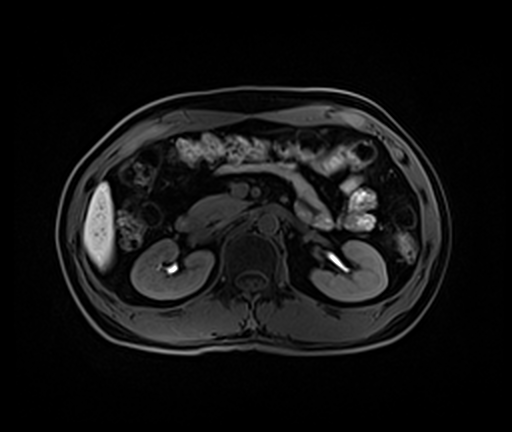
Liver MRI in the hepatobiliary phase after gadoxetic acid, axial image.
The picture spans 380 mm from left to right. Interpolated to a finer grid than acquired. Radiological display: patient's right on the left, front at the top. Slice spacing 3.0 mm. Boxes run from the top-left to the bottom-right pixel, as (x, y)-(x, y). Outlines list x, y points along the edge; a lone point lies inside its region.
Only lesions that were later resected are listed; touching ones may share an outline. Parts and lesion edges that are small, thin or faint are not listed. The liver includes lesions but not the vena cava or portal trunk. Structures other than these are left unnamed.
The liver lies at (84, 180)-(111, 269). Right paraspinal musculature: (132, 294)-(247, 337). Left paraspinal musculature: (256, 300)-(371, 339).